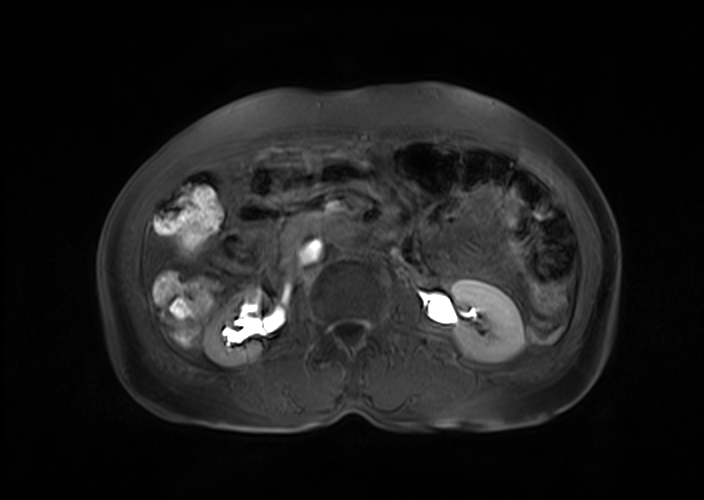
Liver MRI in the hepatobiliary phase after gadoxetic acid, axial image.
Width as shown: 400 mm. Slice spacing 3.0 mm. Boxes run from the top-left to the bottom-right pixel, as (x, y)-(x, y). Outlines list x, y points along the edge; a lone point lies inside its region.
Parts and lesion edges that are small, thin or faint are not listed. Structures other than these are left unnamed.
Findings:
- Right paraspinal muscle group (erector spinae): (295, 381)
- Left paraspinal muscle group (erector spinae): (394, 376)